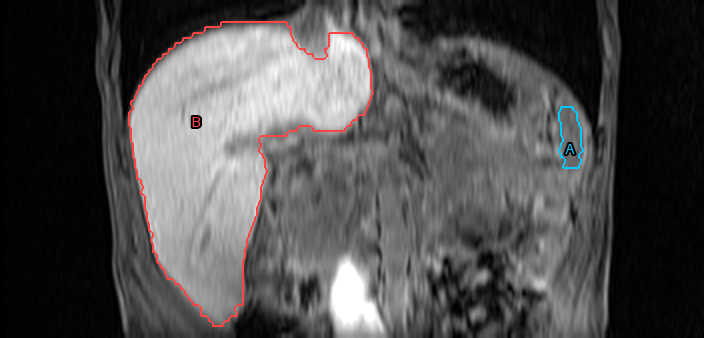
Preoperative liver MRI, hepatobiliary phase (gadoxetate), coronal reformat, with regions outlined and lettered.
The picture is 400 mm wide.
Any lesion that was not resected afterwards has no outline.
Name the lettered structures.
A: spleen
B: liver